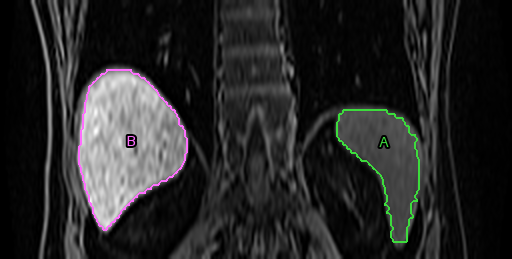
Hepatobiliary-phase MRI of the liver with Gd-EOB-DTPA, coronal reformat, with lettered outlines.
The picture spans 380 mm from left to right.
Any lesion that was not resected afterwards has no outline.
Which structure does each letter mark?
A: spleen
B: liver